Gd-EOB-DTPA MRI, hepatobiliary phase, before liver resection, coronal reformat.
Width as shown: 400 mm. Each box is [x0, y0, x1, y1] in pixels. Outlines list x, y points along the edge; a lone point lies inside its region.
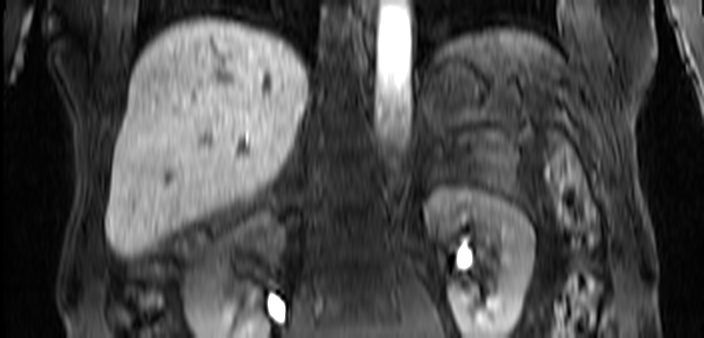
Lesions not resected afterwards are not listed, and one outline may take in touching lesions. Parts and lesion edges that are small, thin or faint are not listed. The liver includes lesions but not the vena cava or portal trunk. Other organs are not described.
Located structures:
- Liver: [106, 21, 307, 252]
This slice passes through no resected lesion.